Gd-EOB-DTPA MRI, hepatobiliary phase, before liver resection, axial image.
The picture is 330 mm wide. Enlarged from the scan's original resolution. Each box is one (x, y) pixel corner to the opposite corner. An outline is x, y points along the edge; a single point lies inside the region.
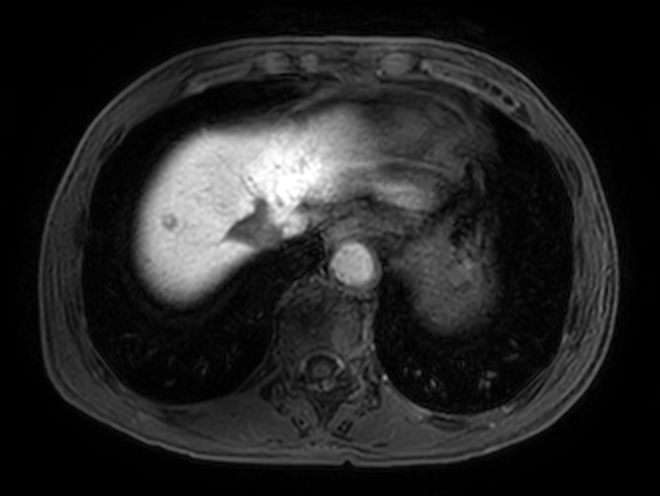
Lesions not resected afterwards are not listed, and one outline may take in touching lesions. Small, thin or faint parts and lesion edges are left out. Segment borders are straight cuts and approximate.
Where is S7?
Outline 224,238 245,246 247,251 215,283 195,297 174,299 164,295 152,285 144,271 142,252 217,242.
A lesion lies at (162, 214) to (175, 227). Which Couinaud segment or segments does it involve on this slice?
S8.
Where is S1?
Outline 280,208 299,208 311,214 305,229 297,235 284,235 274,221 274,212.
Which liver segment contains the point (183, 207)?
S8.
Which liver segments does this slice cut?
S1, S2, S4, S7 and S8.
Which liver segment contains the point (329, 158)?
S2.